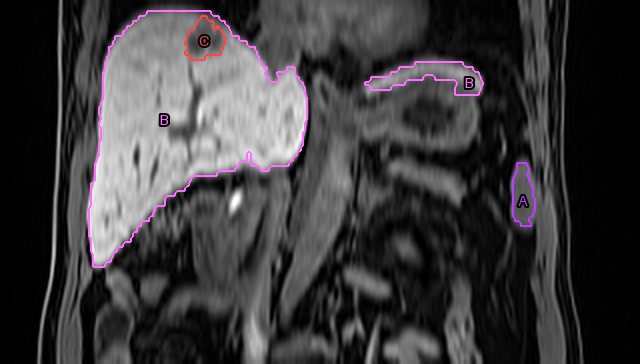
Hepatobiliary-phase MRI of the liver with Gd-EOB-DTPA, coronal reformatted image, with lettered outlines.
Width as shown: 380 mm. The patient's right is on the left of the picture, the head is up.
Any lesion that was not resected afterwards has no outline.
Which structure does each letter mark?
A: spleen
B: liver
C: lesion (later resected)